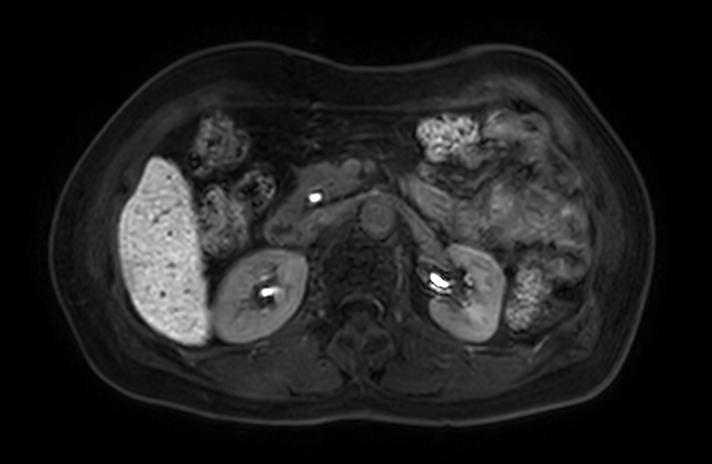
Liver MRI in the hepatobiliary phase after gadoxetic acid, axial slice.
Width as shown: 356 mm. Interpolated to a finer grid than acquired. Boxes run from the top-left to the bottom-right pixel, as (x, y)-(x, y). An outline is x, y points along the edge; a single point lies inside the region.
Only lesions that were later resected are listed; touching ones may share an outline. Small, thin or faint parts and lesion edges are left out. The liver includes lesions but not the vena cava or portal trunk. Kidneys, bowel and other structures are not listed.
Liver: outline (154, 158) (171, 164) (179, 172) (189, 196) (207, 312) (205, 337) (197, 343) (170, 337) (140, 313) (124, 269) (120, 218) (138, 189) (148, 162). The right paraspinal muscle group (erector spinae) occupies outline (310, 338) (319, 340) (330, 362) (338, 361) (332, 355) (336, 344) (355, 352) (351, 367) (337, 362) (345, 383) (335, 391) (302, 393) (286, 387) (291, 397) (270, 397) (238, 389) (210, 371) (218, 362) (259, 360). The left paraspinal muscle group (erector spinae) is seen at outline (416, 338) (429, 338) (466, 358) (478, 354) (523, 356) (525, 363) (503, 381) (467, 393) (447, 389) (410, 391) (388, 381) (394, 360) (390, 357) (387, 367) (380, 367) (378, 356) (388, 346) (395, 346) (397, 359) (405, 364).
No lesion that was later resected is cut by this slice.